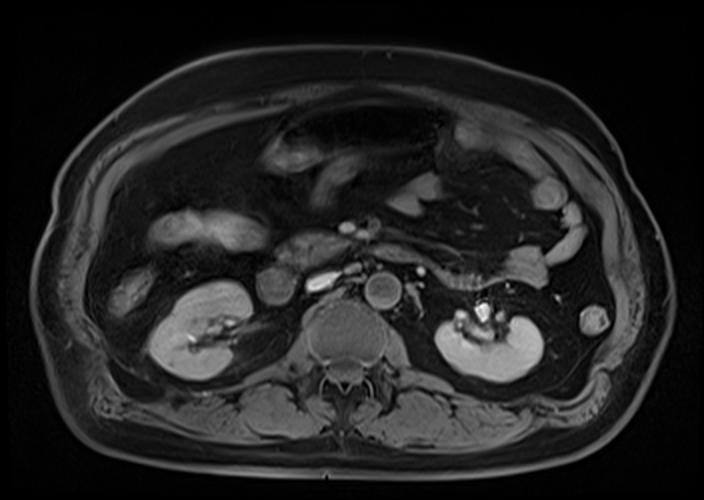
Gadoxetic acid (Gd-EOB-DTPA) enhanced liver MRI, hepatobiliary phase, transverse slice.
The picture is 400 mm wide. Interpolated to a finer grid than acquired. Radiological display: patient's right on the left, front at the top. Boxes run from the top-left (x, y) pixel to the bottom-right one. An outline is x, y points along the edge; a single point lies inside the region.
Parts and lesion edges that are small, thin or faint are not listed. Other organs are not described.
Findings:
- Right paraspinal musculature: (178, 388) to (333, 441)
- Left paraspinal musculature: (352, 394) to (521, 449)